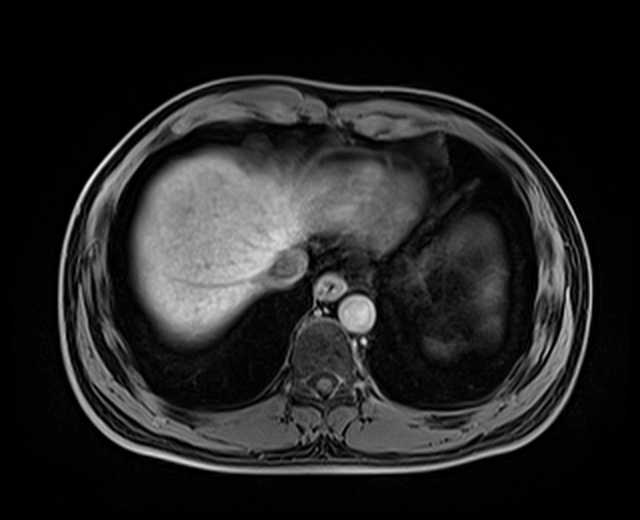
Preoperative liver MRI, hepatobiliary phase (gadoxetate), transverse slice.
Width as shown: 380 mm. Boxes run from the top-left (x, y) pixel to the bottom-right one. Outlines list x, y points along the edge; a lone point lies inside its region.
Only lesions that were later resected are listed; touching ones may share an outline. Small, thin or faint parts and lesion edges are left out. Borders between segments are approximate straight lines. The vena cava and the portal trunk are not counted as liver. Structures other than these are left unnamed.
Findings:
- Liver: outline 202,154 223,154 246,170 271,172 282,182 307,188 311,199 303,233 280,249 269,265 257,274 253,282 255,291 209,333 182,337 164,327 142,293 136,267 136,226 148,192 156,180 174,164